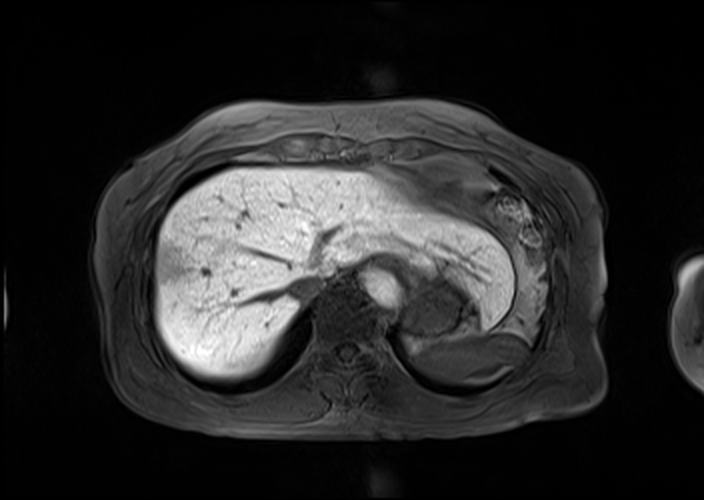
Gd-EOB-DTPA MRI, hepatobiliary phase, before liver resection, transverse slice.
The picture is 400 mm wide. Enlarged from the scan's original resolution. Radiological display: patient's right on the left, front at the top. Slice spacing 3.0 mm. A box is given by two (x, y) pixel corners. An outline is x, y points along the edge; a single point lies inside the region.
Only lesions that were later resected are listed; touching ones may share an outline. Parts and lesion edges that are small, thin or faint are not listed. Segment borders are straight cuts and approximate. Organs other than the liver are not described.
Couinaud segment II: outline (296, 170) (367, 174) (412, 208) (459, 220) (493, 236) (511, 264) (513, 295) (507, 311) (491, 327) (484, 329) (478, 302) (465, 287) (451, 277) (436, 275) (389, 251) (376, 251) (339, 265) (325, 261) (314, 263). Couinaud segment IV occupies outline (236, 168) (295, 170) (313, 260) (311, 267) (302, 269) (256, 251) (172, 211) (176, 202) (190, 190). Couinaud segment VII occupies outline (268, 294) (289, 296) (297, 309) (279, 332) (267, 359) (241, 375) (208, 375) (192, 369) (170, 349) (158, 323) (158, 310). Couinaud segment VIII lies at outline (170, 212) (177, 212) (256, 252) (297, 266) (305, 273) (277, 293) (158, 309) (158, 242).
No lesion that was later resected is cut by this slice.